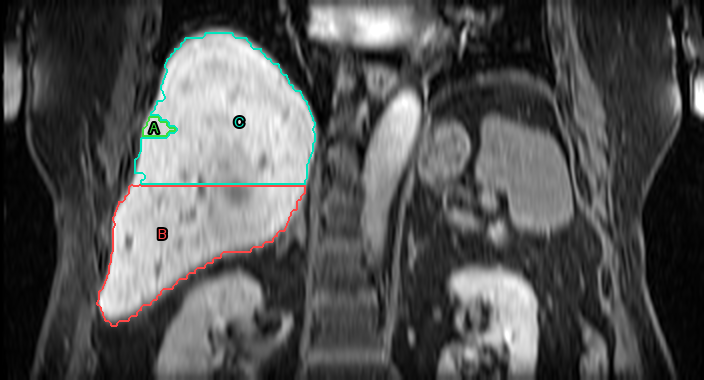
Gd-EOB-DTPA MRI, hepatobiliary phase, before liver resection, coronal reformat, with regions outlined and lettered.
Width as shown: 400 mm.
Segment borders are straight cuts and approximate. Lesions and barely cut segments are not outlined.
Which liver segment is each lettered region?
A: segment 8
B: segment 6
C: segment 7